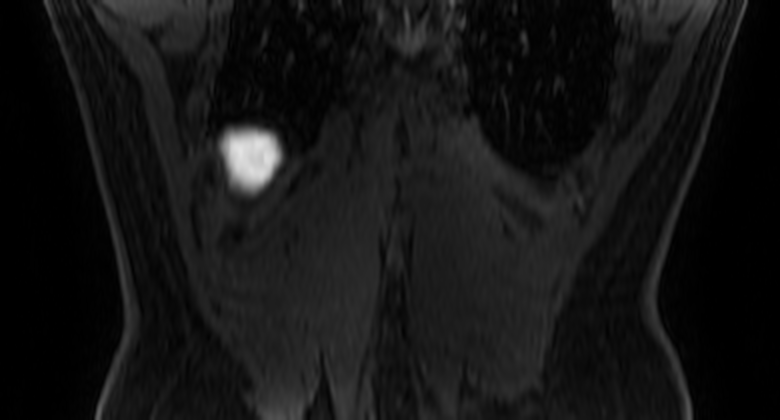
Gadoxetic acid (Gd-EOB-DTPA) enhanced liver MRI, hepatobiliary phase, coronal reformatted image.
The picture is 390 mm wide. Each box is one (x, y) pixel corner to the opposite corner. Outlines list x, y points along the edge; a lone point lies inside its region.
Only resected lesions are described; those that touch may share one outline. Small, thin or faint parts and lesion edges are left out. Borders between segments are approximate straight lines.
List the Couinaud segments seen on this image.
S6 and S7.